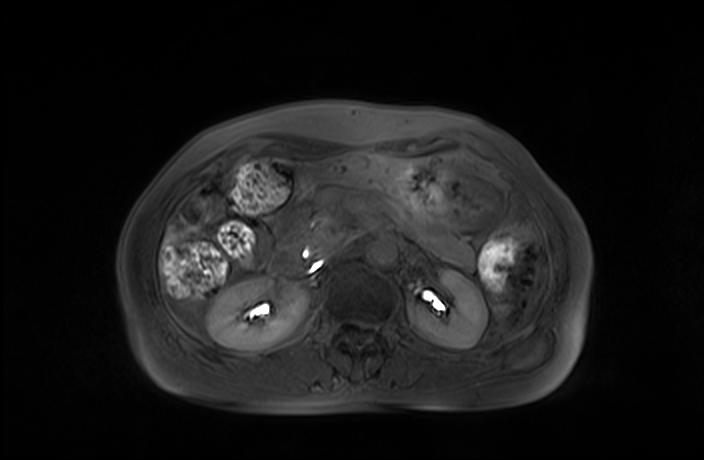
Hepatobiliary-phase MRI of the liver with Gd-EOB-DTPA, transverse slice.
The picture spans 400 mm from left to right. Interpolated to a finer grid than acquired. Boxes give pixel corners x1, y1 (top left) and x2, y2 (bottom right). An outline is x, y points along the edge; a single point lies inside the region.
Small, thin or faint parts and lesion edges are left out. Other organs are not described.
Spleen: x1=512 y1=244 x2=539 y2=309. The right paraspinal muscle group lies at (287, 374). The left paraspinal muscle group lies at (407, 365).